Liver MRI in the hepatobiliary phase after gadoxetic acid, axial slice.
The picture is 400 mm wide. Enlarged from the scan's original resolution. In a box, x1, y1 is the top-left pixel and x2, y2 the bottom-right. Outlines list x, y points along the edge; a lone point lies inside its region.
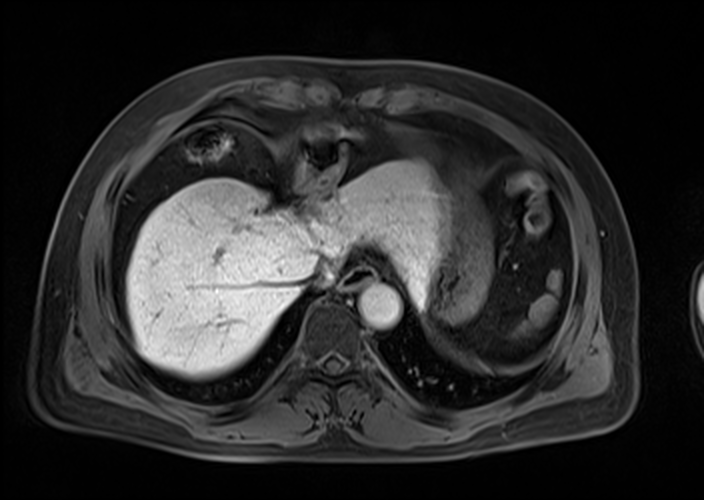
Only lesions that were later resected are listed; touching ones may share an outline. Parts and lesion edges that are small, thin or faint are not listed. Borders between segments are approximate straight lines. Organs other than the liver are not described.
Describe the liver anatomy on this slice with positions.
Segment II occupies outline 392,160 421,160 433,170 439,214 435,247 441,248 441,261 431,276 421,311 414,309 392,254 379,245 356,241 341,257 326,253 326,226 332,221 340,188. Segment IV is seen at outline 236,182 238,184 249,184 250,186 253,186 254,188 257,188 258,190 261,190 263,192 263,205 261,207 258,207 245,193 242,193 242,190 240,189 240,186 and outline 310,206 321,210 321,219 325,222 325,253 317,254 317,265 310,265 264,215 287,210 298,216 309,216. Segment VII is seen at outline 280,284 301,284 301,291 283,308 257,349 237,367 226,369 215,377 182,377 156,367 140,355 134,343 126,292. Segment VIII occupies outline 208,178 235,180 241,193 313,266 313,273 295,283 279,285 126,291 130,254 144,220 156,206 182,188. The focal liver lesion is seen at outline 310,206 313,206 314,208 319,208 323,215 320,215 319,217 314,217 313,215 310,215, in segment IV, measuring 8 mm on this slice, hypointense relative to the liver.